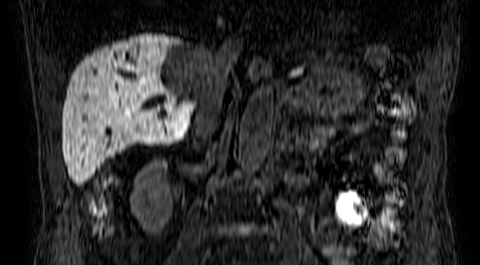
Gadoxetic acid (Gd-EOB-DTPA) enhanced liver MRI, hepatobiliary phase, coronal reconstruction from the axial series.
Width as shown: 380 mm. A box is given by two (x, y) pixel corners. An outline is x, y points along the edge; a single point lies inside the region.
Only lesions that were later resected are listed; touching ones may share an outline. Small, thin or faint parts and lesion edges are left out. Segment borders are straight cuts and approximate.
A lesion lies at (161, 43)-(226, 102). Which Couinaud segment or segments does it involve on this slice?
Segment VII.
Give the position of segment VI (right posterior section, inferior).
Outline (126, 96) (194, 96) (196, 102) (193, 103) (194, 108) (188, 111) (179, 138) (166, 140) (165, 143) (159, 131) (161, 129) (165, 131) (166, 126) (159, 125) (157, 120) (143, 110) (132, 108) (132, 103).
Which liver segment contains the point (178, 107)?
Segment VI (right posterior section, inferior).
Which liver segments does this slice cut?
Segments V, VI, VII and VIII.
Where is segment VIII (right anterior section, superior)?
Outline (113, 43) (117, 45) (114, 52) (124, 63) (124, 67) (121, 68) (122, 80) (127, 81) (128, 86) (122, 91) (122, 95) (67, 95) (69, 81) (78, 66) (92, 53) (97, 53) (98, 50).
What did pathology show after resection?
Hepatocellular carcinoma.